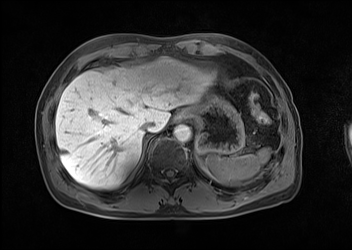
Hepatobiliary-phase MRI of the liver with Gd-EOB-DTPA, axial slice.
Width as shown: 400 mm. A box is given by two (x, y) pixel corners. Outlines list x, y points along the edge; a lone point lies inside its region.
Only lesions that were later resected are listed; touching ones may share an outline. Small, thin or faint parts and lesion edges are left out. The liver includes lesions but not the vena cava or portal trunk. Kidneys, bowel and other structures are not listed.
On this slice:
- Liver: (55, 57)-(214, 189)
- Spleen: (207, 149)-(268, 180)
No resected lesion lies on this slice.